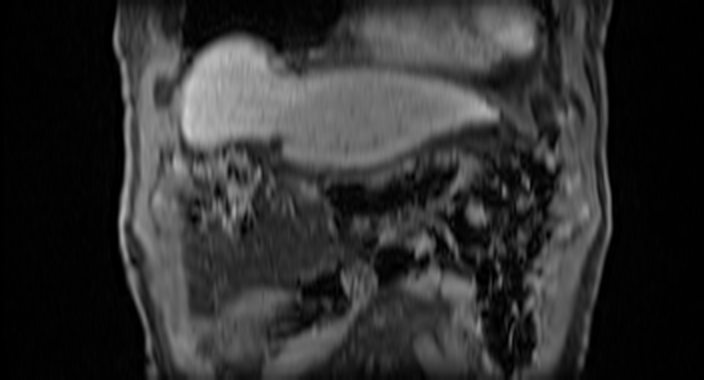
Gadoxetic acid (Gd-EOB-DTPA) enhanced liver MRI, hepatobiliary phase, coronal reformatted image.
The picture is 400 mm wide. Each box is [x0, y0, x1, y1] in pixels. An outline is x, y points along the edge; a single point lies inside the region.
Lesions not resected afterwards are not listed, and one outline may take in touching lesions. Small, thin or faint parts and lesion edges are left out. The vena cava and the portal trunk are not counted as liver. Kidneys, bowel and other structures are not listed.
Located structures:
- Liver: outline 227,32 252,37 265,67 277,69 277,77 292,84 315,74 424,74 460,84 491,106 499,120 435,131 408,152 366,168 285,163 282,136 186,141 180,106 188,69 202,48 214,48
This slice passes through no resected lesion.